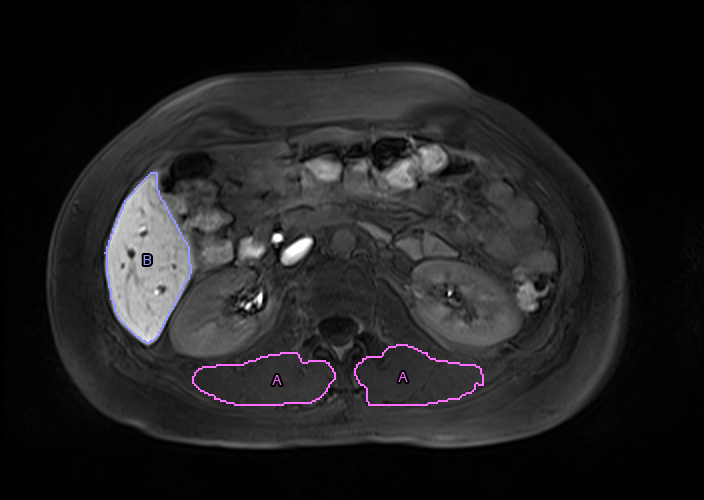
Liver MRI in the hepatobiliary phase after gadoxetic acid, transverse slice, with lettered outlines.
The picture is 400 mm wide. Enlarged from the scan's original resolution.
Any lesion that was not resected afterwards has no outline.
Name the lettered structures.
A: back muscle group (paraspinal)
B: liver